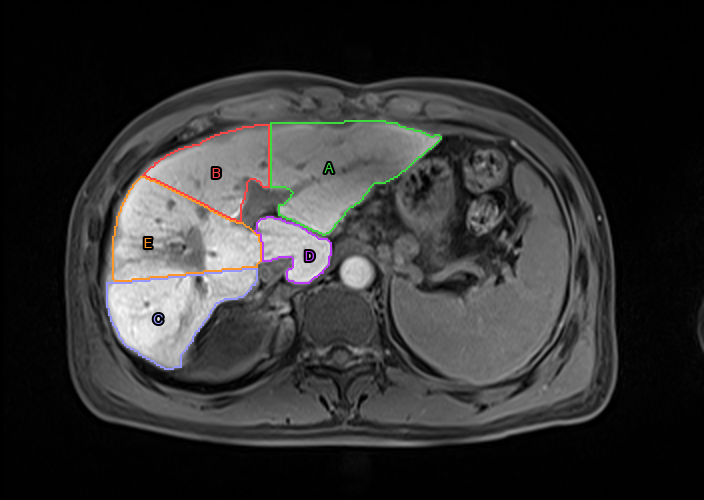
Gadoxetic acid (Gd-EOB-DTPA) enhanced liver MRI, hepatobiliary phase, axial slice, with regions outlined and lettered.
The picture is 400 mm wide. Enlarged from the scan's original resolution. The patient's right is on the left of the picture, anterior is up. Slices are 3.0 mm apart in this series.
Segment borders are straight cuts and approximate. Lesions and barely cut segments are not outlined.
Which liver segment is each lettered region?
A: segment 2
B: segment 4
C: segment 7
D: segment 1
E: segment 8